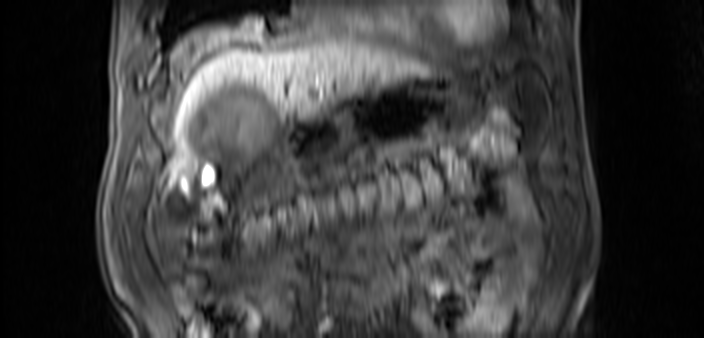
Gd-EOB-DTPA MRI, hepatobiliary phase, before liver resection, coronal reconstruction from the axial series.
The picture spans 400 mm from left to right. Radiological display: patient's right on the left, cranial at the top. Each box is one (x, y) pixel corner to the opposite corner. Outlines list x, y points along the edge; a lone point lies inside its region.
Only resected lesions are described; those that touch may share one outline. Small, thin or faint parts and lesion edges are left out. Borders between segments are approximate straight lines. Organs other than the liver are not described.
Couinaud segment II: outline 315,42 376,42 379,48 393,48 395,53 418,58 427,72 375,83 372,89 359,89 342,99 298,99. Couinaud segment III lies at outline 295,100 332,100 333,104 316,115 295,115 292,110. Couinaud segment IV: outline 307,42 313,43 307,72 291,110 285,112 285,135 274,152 265,152 252,163 231,163 228,157 182,157 174,135 176,117 186,91 205,63 228,48 278,53 280,48 304,48. Lesion: (186, 79) to (285, 163), located in Couinaud segment IV, longest diameter 58 mm here, hypointense relative to the liver.